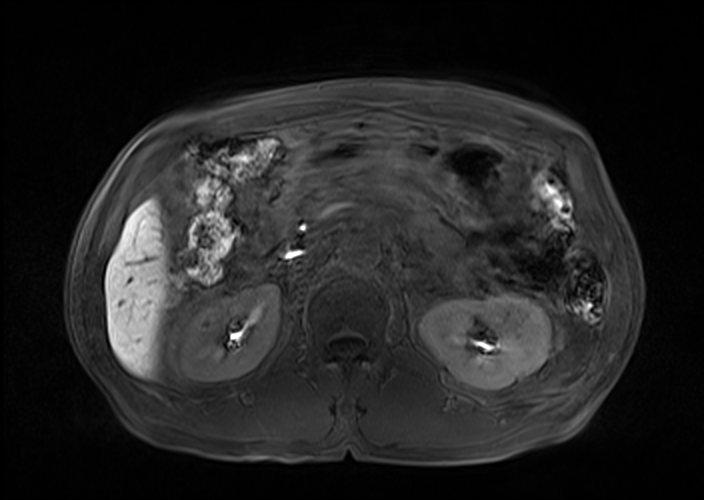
Gd-EOB-DTPA MRI, hepatobiliary phase, before liver resection, axial slice.
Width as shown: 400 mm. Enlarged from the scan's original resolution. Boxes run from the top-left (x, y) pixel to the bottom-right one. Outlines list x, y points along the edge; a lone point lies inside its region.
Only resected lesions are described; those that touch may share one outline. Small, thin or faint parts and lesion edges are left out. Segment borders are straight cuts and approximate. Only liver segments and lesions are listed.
Couinaud segment V lies at outline 152,196 157,198 161,210 163,229 159,255 167,272 165,295 108,297 108,258 118,243 128,214. Couinaud segment VI lies at outline 146,296 165,296 165,311 155,373 140,377 130,373 114,355 108,333 106,298.